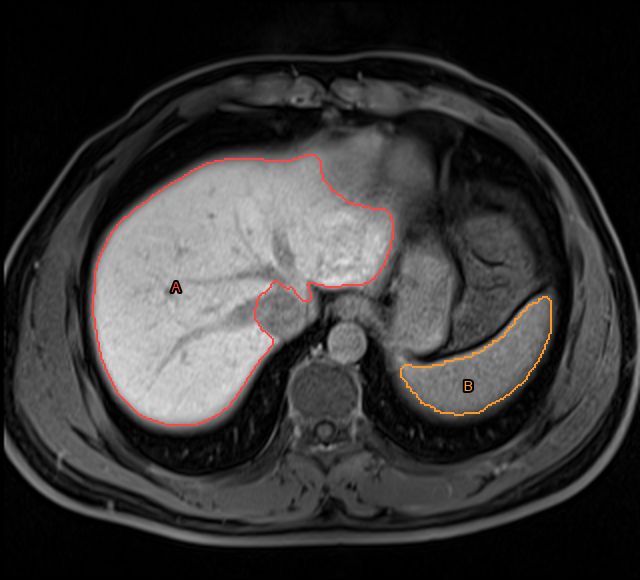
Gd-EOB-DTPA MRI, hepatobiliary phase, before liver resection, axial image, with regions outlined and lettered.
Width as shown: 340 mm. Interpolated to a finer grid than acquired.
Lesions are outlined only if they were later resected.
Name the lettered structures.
A: liver
B: spleen